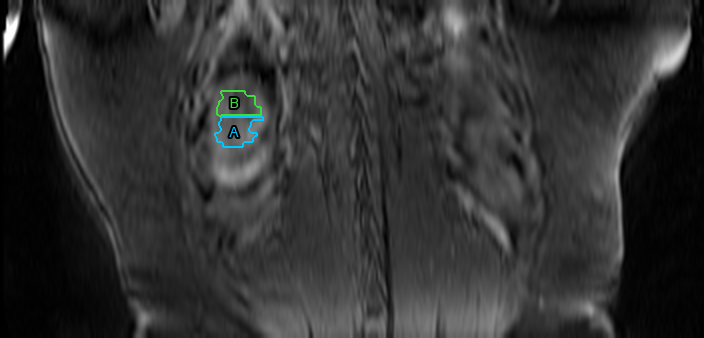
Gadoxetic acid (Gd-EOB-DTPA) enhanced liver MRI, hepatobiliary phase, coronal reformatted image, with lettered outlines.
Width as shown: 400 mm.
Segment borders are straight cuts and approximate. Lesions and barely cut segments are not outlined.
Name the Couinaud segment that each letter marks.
A: S6
B: S7